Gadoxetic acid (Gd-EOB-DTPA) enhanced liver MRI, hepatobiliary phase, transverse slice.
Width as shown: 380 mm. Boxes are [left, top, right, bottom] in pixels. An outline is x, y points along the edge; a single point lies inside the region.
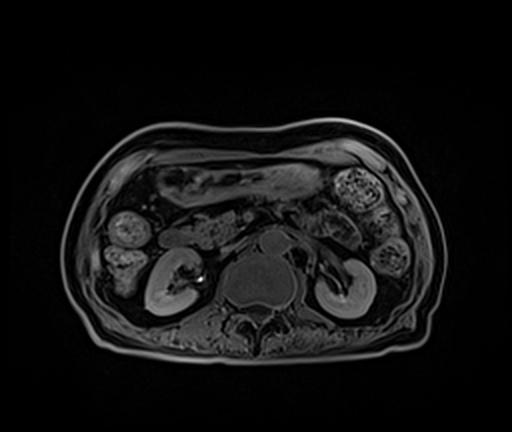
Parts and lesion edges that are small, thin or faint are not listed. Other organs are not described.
Anatomy and findings:
- Right paraspinal musculature: outline 210,312 225,314 223,321 233,324 235,333 245,338 245,353 208,353 193,347 166,347 158,341 158,334 199,322
- Left paraspinal musculature: outline 290,326 319,326 328,332 355,330 357,337 347,345 328,347 309,353 272,353 266,351 266,342 278,334 285,334